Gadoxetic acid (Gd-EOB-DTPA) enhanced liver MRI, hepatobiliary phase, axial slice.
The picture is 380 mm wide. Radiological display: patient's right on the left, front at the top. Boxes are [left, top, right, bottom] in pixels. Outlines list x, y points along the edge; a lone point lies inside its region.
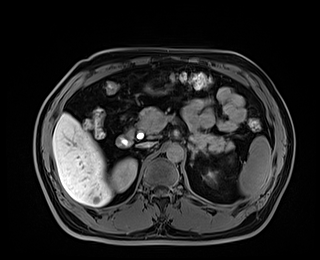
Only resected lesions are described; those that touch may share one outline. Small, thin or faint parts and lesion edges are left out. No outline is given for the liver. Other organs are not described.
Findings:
- Spleen: [241, 138, 269, 193]
- Right paraspinal muscle group: [97, 200, 158, 229]
- Left paraspinal muscle group: [167, 199, 231, 228]
- Hepatic lesion: [93, 196, 99, 204]; measuring 12 mm on this slice